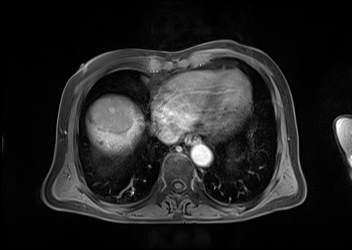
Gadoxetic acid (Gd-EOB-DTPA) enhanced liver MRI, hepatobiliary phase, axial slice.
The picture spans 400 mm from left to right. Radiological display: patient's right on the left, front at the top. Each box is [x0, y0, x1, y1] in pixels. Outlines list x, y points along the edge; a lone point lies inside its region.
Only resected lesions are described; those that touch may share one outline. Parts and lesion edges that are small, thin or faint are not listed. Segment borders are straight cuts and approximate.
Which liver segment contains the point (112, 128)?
Segment 8.
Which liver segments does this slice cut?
Segments 4 and 8.
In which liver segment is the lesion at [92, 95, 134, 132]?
Segment 8, partly also segment 4.
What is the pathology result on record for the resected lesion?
Hepatocellular carcinoma.